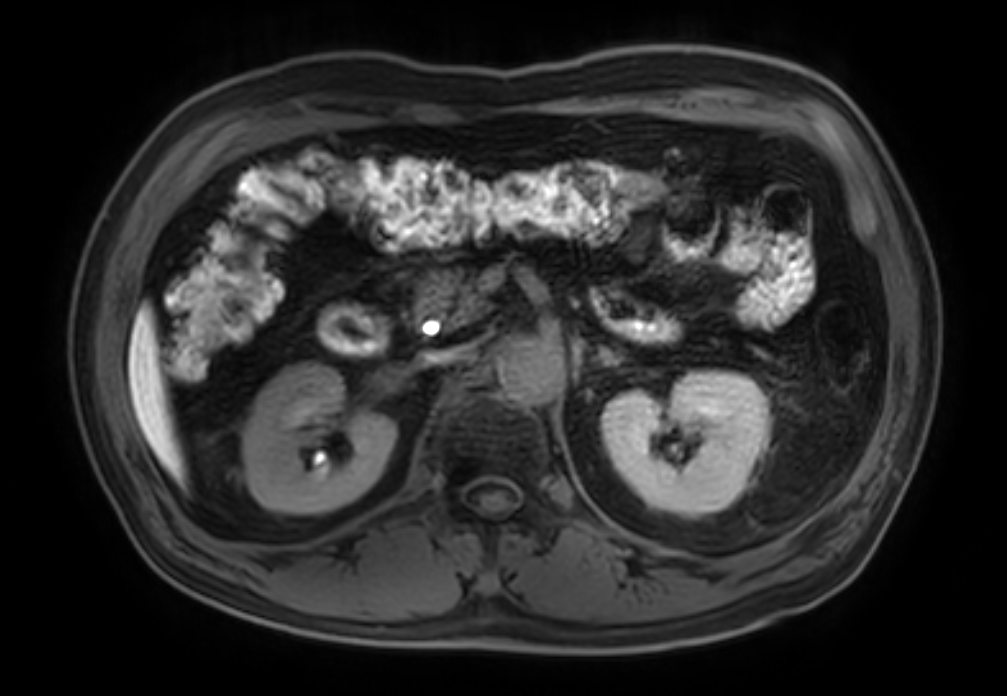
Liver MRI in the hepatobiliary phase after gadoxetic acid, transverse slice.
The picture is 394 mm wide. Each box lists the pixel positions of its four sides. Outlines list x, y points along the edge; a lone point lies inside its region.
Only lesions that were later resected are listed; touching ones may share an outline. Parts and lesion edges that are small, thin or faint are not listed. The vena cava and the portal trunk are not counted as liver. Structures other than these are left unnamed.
The liver is seen at outline (148, 299) (157, 323) (160, 387) (171, 415) (173, 434) (181, 442) (181, 464) (187, 467) (190, 478) (186, 487) (156, 458) (134, 414) (129, 377) (132, 331) (137, 310). The right paraspinal muscle group is seen at outline (408, 517) (429, 517) (444, 532) (469, 533) (480, 546) (480, 568) (463, 580) (461, 597) (451, 609) (426, 615) (314, 610) (287, 600) (274, 586) (279, 571) (309, 557) (335, 558) (352, 566) (357, 540) (383, 523). The left paraspinal muscle group is seen at outline (572, 522) (601, 526) (624, 545) (631, 577) (667, 568) (712, 583) (712, 592) (692, 607) (630, 617) (559, 616) (535, 610) (510, 588) (513, 577) (500, 559) (502, 537) (523, 533) (548, 549).